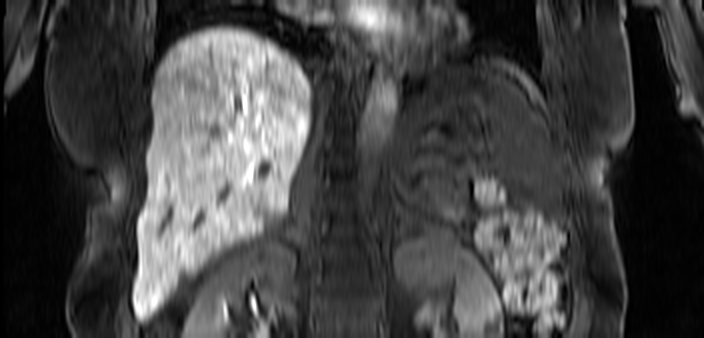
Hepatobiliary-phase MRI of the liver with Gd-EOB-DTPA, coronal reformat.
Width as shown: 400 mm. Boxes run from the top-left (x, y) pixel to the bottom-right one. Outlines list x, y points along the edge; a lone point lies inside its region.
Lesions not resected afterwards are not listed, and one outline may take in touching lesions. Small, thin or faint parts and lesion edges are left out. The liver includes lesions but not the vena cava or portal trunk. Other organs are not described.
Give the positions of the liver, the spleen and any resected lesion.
The liver is seen at (132, 26) to (315, 321). Spleen: outline 487,79 510,79 529,109 543,122 545,141 559,175 558,200 537,200 506,172 502,162 502,122 496,114 496,85 486,83. The liver lesion lies at (256, 195) to (269, 216), 14 mm across on this slice, hypointense relative to the liver.